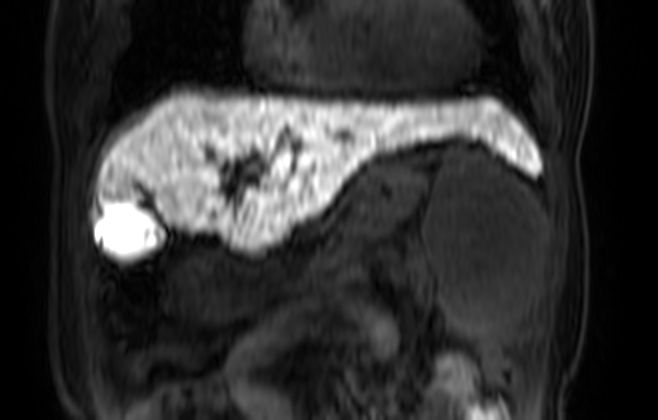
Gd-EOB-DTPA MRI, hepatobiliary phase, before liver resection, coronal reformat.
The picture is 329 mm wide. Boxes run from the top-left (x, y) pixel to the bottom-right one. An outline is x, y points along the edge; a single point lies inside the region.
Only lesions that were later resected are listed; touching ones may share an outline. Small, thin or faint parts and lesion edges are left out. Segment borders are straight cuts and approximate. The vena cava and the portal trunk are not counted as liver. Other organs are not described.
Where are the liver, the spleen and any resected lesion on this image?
The liver occupies outline 177,84 303,100 492,92 531,133 541,174 525,175 478,139 385,147 361,161 367,166 316,219 291,227 262,259 249,259 210,231 161,227 168,217 140,183 96,178 114,146 108,137 126,132 133,112. The spleen is seen at outline 447,152 478,152 512,172 503,182 528,192 543,217 535,277 543,282 531,314 515,319 515,330 506,335 461,335 440,310 440,281 422,253 428,250 424,213 440,190 440,161.
No resected lesion lies on this slice.